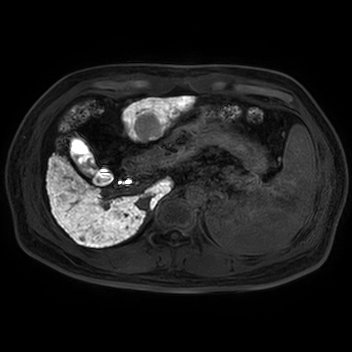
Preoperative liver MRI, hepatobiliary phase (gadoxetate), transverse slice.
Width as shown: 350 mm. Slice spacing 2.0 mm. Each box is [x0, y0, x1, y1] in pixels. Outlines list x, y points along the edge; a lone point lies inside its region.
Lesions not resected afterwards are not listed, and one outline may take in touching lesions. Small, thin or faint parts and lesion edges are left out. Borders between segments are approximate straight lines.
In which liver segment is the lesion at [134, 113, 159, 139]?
Segment 3.
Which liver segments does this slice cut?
Segments 1, 3, 5 and 6.
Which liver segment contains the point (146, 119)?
Segment 3.
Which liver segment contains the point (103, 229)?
Segment 6.
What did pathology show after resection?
High-grade dysplastic nodules.